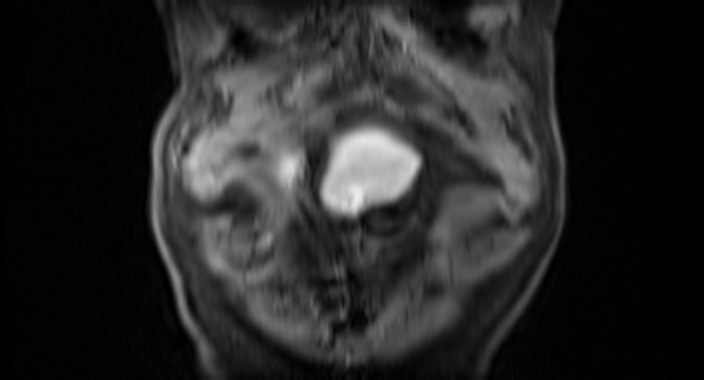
Liver MRI in the hepatobiliary phase after gadoxetic acid, coronal reformatted image.
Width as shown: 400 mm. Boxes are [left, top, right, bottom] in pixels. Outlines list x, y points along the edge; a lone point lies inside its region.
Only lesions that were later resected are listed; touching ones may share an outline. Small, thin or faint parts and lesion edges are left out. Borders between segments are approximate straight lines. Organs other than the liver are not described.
S2 lies at outline 351,132 386,132 387,135 391,138 391,141 390,142 343,142 342,138 343,137 348,137. S3: outline 341,142 401,143 403,148 410,148 417,159 413,178 404,189 389,194 386,200 366,200 356,210 333,210 322,199 322,186 334,149.